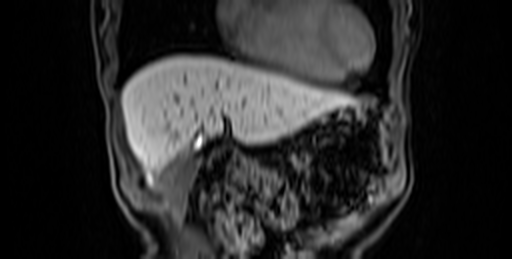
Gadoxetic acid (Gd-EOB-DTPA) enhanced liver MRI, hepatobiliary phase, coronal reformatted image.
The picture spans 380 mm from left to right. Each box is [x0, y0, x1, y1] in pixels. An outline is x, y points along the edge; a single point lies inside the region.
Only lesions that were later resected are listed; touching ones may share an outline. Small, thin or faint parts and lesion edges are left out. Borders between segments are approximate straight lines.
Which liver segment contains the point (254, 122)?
Segment III.
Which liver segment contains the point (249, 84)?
Segment II.
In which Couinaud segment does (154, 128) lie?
Segment V.
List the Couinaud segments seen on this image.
Segments II, III, IV, V and VIII.